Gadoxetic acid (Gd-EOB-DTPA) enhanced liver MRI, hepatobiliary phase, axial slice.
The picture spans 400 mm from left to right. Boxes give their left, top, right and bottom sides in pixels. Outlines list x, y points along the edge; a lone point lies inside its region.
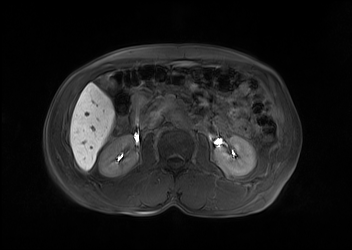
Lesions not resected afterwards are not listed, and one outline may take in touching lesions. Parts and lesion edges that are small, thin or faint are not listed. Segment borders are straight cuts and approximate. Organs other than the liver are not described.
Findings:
- S5: left=71, top=83, right=114, bottom=130
- S6: left=71, top=130, right=109, bottom=169